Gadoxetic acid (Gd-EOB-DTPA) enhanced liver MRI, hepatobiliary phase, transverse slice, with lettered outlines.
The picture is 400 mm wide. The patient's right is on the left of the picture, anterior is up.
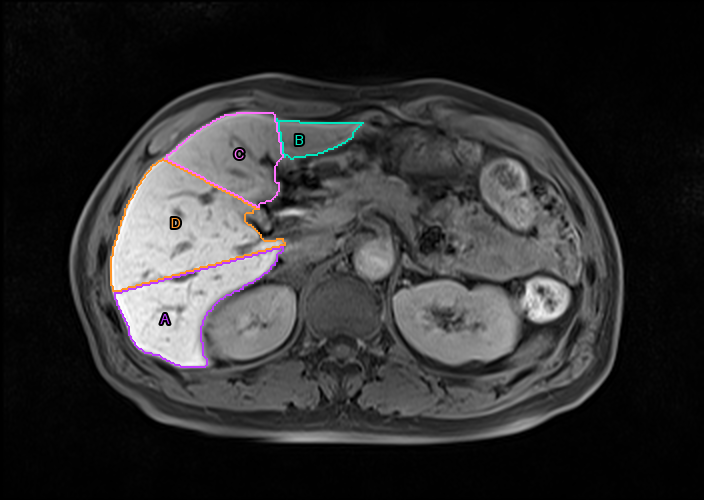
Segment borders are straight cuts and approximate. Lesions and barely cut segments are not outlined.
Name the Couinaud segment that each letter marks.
A: Couinaud segment VI
B: Couinaud segment III
C: Couinaud segment IV
D: Couinaud segment V